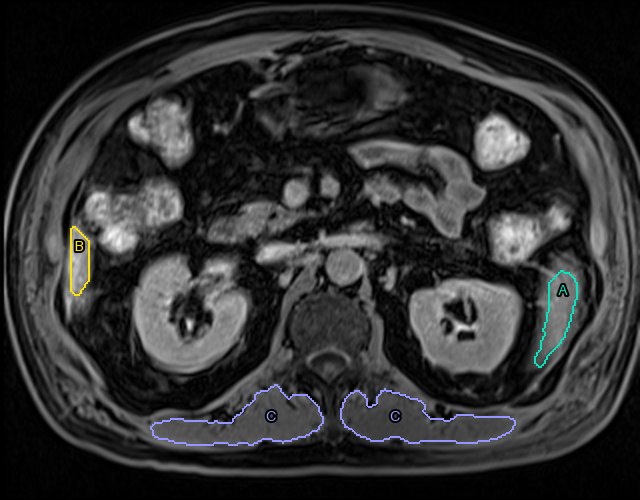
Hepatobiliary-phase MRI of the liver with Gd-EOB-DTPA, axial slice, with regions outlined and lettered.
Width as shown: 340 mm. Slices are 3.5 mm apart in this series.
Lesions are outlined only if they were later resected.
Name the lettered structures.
A: spleen
B: liver
C: paraspinal musculature